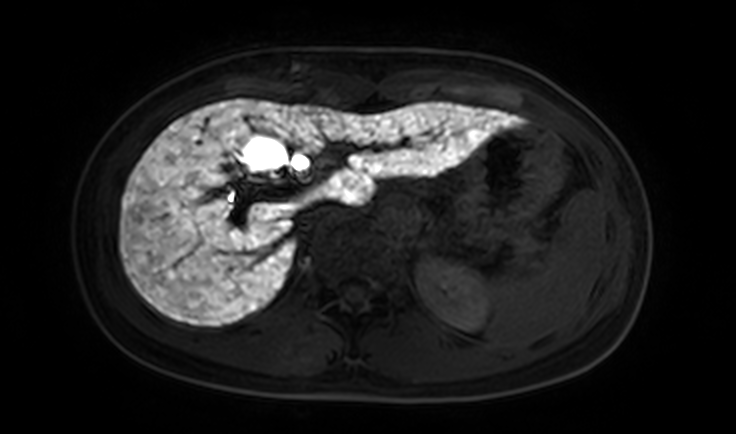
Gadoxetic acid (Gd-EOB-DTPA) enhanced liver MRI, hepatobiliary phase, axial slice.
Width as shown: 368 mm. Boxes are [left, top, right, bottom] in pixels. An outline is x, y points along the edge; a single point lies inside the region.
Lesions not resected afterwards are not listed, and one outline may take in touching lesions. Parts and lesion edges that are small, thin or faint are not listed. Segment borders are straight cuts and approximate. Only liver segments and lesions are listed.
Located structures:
- Segment I (caudate lobe): (353, 185)
- Segment III (left lateral section, inferior): (419, 142)
- Segment IV (left medial section): (299, 127)
- Segment V (right anterior section, inferior): (171, 205)
- Segment VI (right posterior section, inferior): (223, 284)
No lesion that was later resected is cut by this slice.